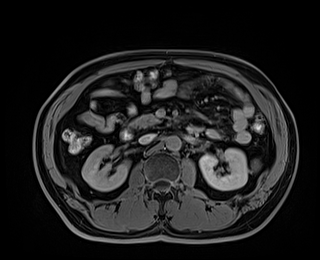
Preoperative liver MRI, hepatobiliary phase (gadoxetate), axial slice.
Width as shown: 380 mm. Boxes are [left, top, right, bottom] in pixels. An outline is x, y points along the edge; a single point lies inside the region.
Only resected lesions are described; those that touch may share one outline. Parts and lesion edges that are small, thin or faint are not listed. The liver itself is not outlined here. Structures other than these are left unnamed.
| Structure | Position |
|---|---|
| right paraspinal muscle group (erector spinae) | [93, 196, 157, 229] |
| left paraspinal muscle group (erector spinae) | [166, 195, 231, 228] |